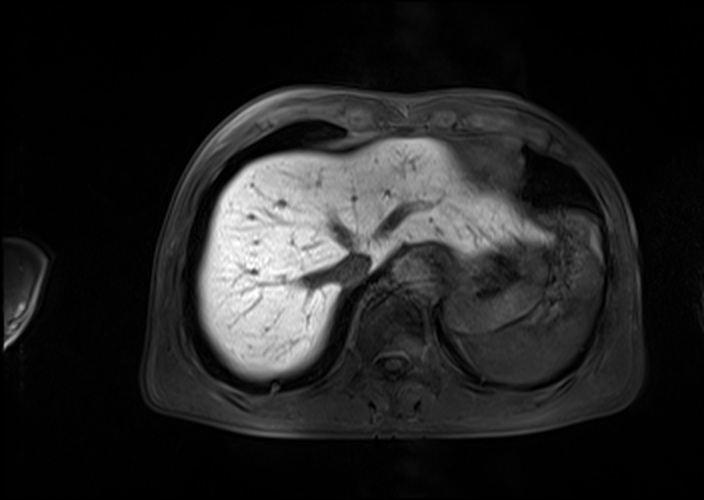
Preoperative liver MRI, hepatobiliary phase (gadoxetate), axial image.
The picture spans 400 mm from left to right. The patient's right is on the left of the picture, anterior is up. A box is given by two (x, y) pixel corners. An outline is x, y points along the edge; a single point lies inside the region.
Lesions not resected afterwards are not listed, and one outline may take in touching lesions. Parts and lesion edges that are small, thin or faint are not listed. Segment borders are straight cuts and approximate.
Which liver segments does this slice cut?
Segments I, II, IV, VII and VIII.
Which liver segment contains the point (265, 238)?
Segment VIII.
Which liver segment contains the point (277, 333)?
Segment VII.